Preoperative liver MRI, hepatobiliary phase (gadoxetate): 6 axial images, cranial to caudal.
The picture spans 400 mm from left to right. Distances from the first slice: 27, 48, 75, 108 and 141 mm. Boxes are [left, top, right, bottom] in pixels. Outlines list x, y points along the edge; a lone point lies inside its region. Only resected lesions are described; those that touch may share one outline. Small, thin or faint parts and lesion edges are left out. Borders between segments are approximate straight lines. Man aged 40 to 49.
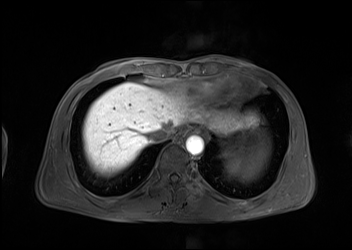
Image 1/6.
Cuts S2, S4, S7 and S8.
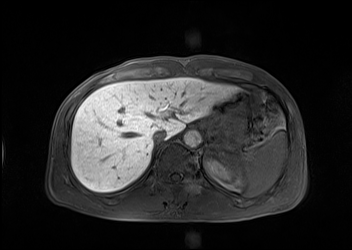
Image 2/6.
Cuts S1, S2, S4, S7 and S8.
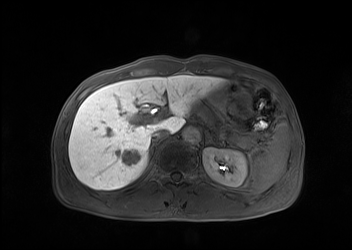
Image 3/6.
Cuts S1, S3, S4, S7 and S8. Hepatic lesion at [121, 149, 141, 166], located in S7, 25 mm across on this slice, hypointense relative to the liver.
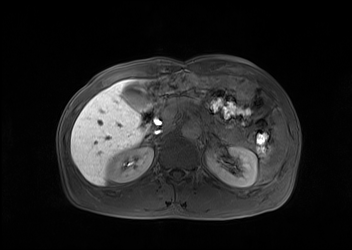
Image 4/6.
Cuts S4, S5 and S6.
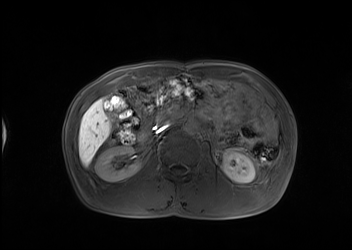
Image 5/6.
Cuts the liver.
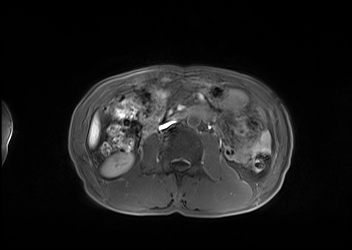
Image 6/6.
Cuts S6.
Overall: hepatic lesion in S7, extending into S6, up to 25 mm across; later resected. Pathology after resection: hepatocellular carcinoma. Non-tumoral liver on pathology: fibrosis or cirrhosis.